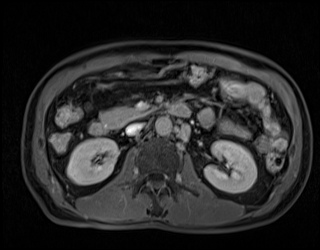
Gadoxetic acid (Gd-EOB-DTPA) enhanced liver MRI, hepatobiliary phase, axial slice.
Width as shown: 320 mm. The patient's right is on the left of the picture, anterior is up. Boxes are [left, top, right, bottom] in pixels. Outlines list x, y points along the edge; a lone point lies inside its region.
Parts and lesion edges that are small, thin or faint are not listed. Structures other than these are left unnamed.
The right paraspinal muscle group (erector spinae) occupies outline 114,190 131,190 133,196 139,194 148,195 151,200 151,208 147,210 148,217 111,221 94,218 79,210 76,206 77,202 82,198 88,198. The left paraspinal muscle group (erector spinae) is seen at outline 179,192 202,195 208,199 234,204 240,208 241,213 236,217 214,224 174,223 165,217 166,212 164,211 161,202 165,196 170,195 175,201.